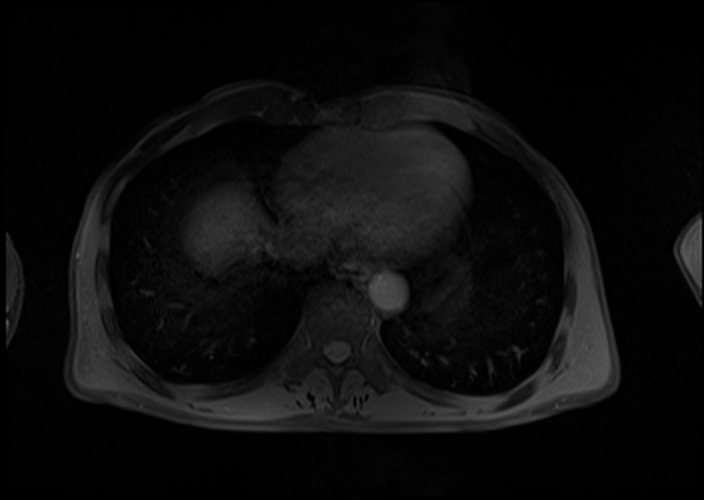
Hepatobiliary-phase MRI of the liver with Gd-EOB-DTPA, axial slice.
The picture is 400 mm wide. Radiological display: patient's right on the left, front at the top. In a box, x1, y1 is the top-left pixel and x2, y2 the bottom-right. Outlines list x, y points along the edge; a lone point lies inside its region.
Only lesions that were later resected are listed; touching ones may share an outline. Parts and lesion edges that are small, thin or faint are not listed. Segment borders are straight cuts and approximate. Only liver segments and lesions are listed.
{"segment VIII (right anterior section, superior)": "(210, 233)"}
No lesion that was later resected is cut by this slice.